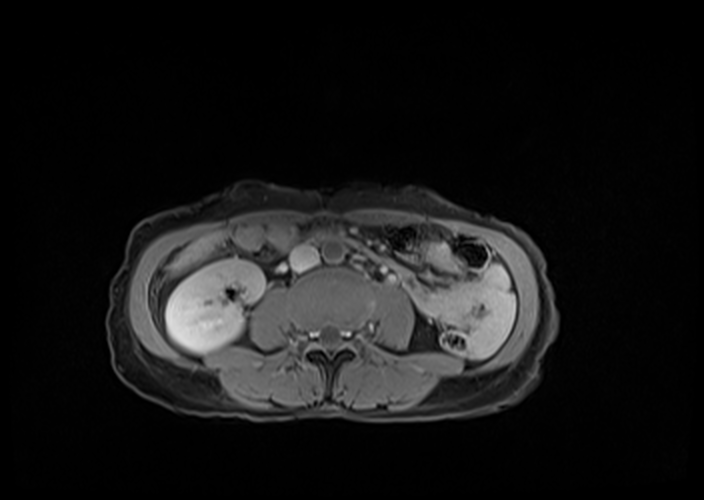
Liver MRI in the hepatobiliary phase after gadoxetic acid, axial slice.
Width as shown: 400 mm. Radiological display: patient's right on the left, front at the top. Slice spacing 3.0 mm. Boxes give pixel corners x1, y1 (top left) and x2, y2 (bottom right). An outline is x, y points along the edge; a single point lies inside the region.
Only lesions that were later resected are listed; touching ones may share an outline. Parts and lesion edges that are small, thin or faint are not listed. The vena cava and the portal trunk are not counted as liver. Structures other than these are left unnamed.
The liver occupies outline 222,230 227,230 229,232 227,239 223,243 208,249 197,261 190,263 187,267 184,267 181,271 178,271 175,275 170,271 170,266 172,265 174,258 180,252 183,252 196,240 201,240 214,232 221,232. The right back muscle group (paraspinal) occupies x1=220 y1=364 x2=317 y2=409. The left back muscle group (paraspinal) is seen at x1=332 y1=354 x2=437 y2=411.
No resected lesion lies on this slice.